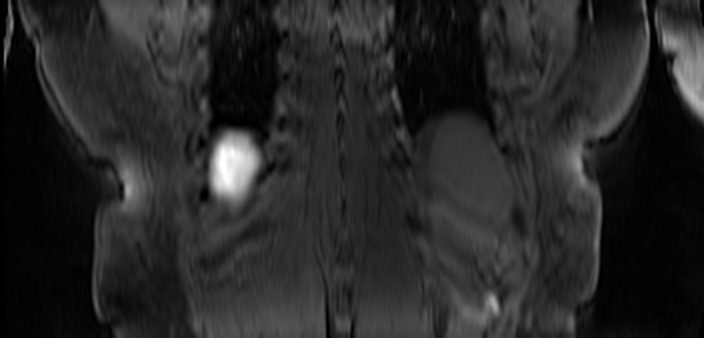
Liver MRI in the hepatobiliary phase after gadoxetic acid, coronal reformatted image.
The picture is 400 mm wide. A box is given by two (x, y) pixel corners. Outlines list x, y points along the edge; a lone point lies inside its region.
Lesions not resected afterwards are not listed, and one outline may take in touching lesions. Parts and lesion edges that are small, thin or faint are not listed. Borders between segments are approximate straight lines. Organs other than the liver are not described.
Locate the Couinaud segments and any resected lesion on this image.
Segment VI occupies outline (213, 163) (261, 165) (257, 183) (247, 196) (247, 204) (241, 207) (242, 216) (231, 216) (220, 200) (212, 199) (212, 191) (206, 180). Segment VII: outline (227, 132) (241, 133) (241, 135) (245, 138) (247, 146) (251, 149) (255, 159) (254, 163) (214, 162) (218, 151) (218, 143) (222, 141) (222, 138).
No lesion that was later resected is cut by this slice.